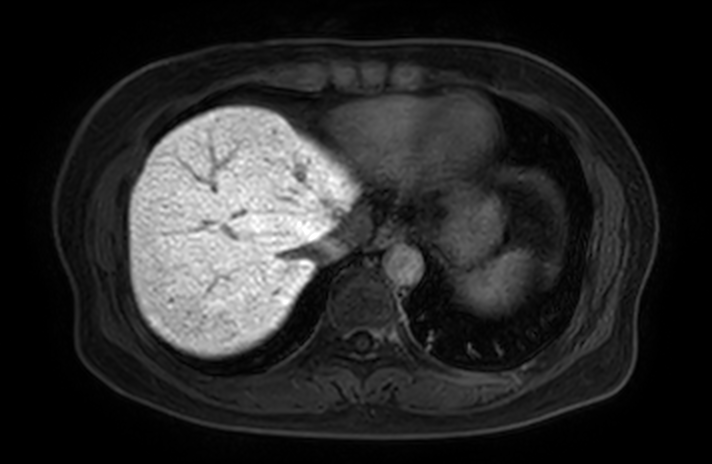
Gd-EOB-DTPA MRI, hepatobiliary phase, before liver resection, transverse slice.
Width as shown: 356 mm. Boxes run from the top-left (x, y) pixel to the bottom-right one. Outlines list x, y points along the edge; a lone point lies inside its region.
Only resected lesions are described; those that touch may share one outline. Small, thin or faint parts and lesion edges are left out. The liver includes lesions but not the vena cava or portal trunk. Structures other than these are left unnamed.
The liver lies at (130, 106) to (353, 355). The spleen lies at (458, 252) to (527, 309).
No resected lesion lies on this slice.